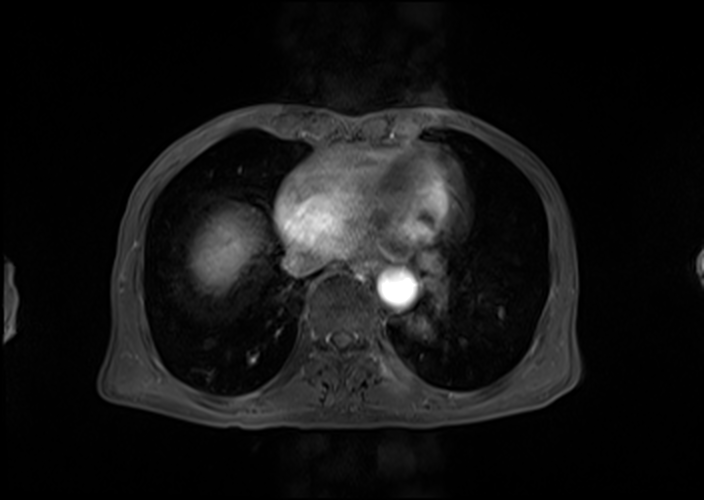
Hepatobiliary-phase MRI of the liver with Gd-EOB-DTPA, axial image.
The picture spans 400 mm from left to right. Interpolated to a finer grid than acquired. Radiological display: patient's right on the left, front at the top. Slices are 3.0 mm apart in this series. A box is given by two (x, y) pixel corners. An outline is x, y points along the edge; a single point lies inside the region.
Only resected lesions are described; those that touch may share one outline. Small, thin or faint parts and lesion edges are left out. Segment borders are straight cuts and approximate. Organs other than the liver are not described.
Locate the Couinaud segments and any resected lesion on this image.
Segment VIII occupies outline (228, 214) (243, 220) (247, 228) (247, 255) (231, 275) (208, 279) (198, 267) (198, 244) (210, 222).